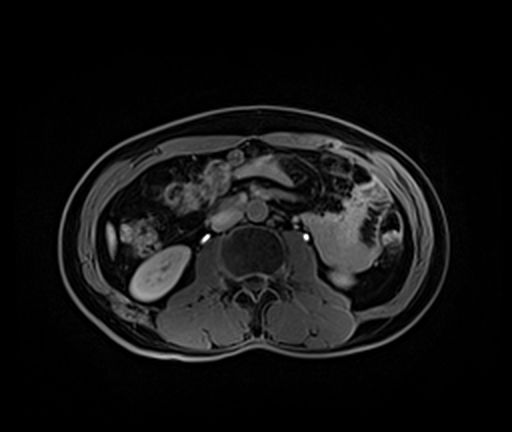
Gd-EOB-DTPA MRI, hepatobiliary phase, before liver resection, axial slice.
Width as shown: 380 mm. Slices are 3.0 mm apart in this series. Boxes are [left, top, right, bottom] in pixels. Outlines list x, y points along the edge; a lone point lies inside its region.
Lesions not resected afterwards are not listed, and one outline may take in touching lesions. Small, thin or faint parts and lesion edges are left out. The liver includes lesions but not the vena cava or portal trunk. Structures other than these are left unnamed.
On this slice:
- Right paraspinal musculature: [156, 300, 249, 349]
- Left paraspinal musculature: [264, 294, 353, 345]
No resected lesion lies on this slice.